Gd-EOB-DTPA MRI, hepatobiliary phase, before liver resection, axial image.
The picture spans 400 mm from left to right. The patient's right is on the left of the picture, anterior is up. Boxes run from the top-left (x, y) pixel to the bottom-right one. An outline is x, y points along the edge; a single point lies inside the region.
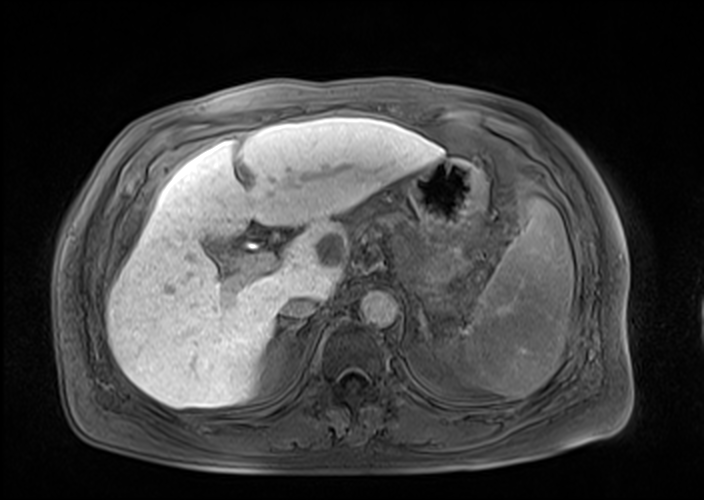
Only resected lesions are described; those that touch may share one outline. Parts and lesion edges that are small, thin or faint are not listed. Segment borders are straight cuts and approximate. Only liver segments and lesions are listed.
Findings:
- Segment I: (312, 264)
- Segment III: (300, 174)
- Segment IV: (204, 193)
- Segment V: (169, 255)
- Segment VI: (188, 352)
- Hepatic lesion: (314, 232) to (345, 267); located in segment I; measuring 21 mm on this slice; hypointense to the surrounding liver